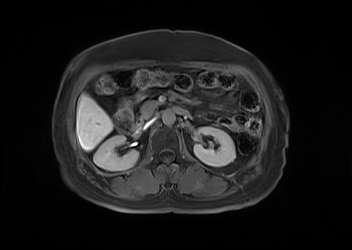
Hepatobiliary-phase MRI of the liver with Gd-EOB-DTPA, transverse slice.
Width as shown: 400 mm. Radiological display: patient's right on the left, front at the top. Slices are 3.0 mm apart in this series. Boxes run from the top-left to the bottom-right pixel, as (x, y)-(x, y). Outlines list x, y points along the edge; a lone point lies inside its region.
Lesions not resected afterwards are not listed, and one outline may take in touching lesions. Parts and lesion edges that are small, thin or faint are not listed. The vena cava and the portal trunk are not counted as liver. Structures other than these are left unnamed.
The liver is seen at outline (83, 92) (86, 93) (106, 113) (112, 122) (112, 130) (92, 150) (85, 150) (76, 136) (77, 102). The right back muscle group (paraspinal) is seen at outline (141, 169) (150, 170) (155, 179) (157, 177) (155, 170) (161, 170) (165, 174) (165, 179) (159, 185) (159, 190) (156, 193) (132, 197) (124, 196) (114, 190) (113, 179) (123, 177) (127, 180) (133, 173). The left back muscle group (paraspinal) is seen at outline (191, 166) (197, 166) (203, 169) (209, 176) (220, 177) (226, 182) (226, 188) (217, 194) (208, 196) (197, 195) (191, 192) (182, 192) (179, 188) (179, 184) (172, 176) (174, 169) (177, 167) (182, 173) (184, 173).